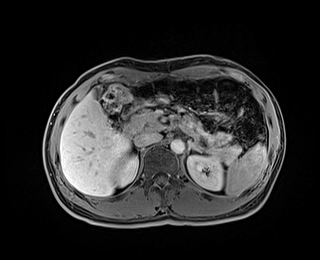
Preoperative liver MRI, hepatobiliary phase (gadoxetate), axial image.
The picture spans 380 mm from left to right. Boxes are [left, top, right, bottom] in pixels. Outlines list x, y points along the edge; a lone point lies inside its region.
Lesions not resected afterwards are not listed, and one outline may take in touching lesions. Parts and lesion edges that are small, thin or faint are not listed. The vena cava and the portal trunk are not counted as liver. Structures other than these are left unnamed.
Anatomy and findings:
- Liver: [60, 90, 129, 195]
- Spleen: outline 258,145 260,145 264,149 264,159 260,169 255,175 255,177 244,186 232,193 228,193 226,189 228,171
- Right back muscle group (paraspinal): [98, 188, 160, 216]
- Left back muscle group (paraspinal): [165, 190, 230, 215]